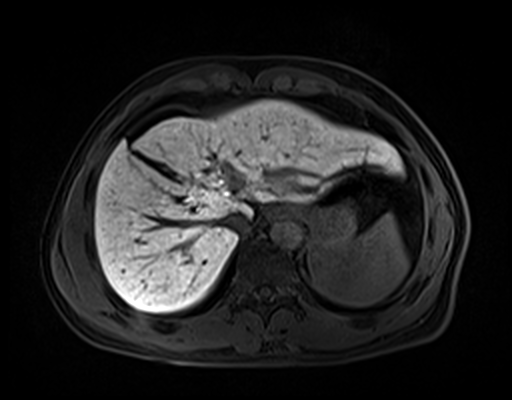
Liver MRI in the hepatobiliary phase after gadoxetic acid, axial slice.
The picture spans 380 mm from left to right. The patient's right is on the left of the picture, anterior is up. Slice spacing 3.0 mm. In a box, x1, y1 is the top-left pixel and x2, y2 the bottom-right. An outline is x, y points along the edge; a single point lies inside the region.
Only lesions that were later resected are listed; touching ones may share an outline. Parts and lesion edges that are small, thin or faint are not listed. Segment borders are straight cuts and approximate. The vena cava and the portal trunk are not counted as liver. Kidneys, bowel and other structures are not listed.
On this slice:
- Liver: outline 262,100 383,140 401,171 360,161 332,173 309,201 258,201 246,195 235,169 222,169 219,185 253,215 230,207 201,222 237,236 209,287 177,309 132,305 108,281 96,243 96,192 108,158 125,142 138,160 183,184 134,142 172,118 217,120
- Spleen: outline 386,216 391,216 395,220 407,260 403,277 391,291 372,299 369,303 352,303 330,295 314,281 310,273 310,262 314,258 322,254 345,254 368,228 373,228
- Hepatic lesion: outline 274,166 289,166 297,170 299,174 297,185 281,195 270,189 262,174 264,170; in segment II; longest diameter 28 mm here; hypointense relative to the liver